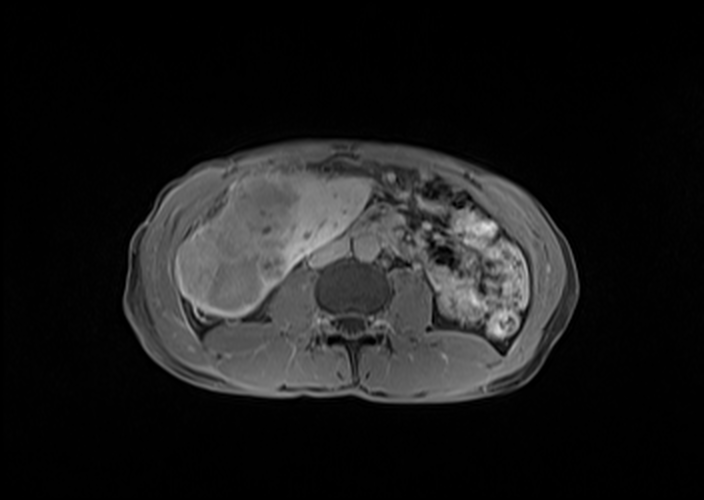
Preoperative liver MRI, hepatobiliary phase (gadoxetate), axial slice.
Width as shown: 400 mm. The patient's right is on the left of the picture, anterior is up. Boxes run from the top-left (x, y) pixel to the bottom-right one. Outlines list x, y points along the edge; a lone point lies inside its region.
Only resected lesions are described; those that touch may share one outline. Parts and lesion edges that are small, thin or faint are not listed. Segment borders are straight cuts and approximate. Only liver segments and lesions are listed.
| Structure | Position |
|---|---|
| Couinaud segment IV | outline 270,170 315,172 326,178 371,178 373,193 353,223 322,245 |
| Couinaud segment V | outline 262,166 269,168 323,246 298,261 295,267 290,267 214,215 234,197 240,180 |
| Couinaud segment VI | outline 214,216 293,268 269,290 265,299 237,317 200,309 180,291 176,281 174,260 182,240 |
| hepatic lesion | outline 256,176 297,180 309,199 287,248 289,267 285,275 255,305 226,311 198,299 184,287 178,250 182,240 226,209 242,180; in Couinaud segments V and VI; 88 mm across on this slice |